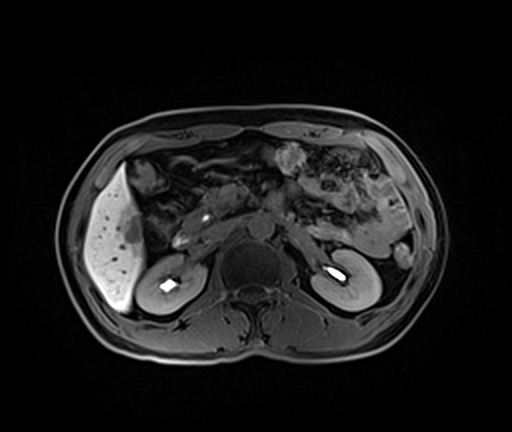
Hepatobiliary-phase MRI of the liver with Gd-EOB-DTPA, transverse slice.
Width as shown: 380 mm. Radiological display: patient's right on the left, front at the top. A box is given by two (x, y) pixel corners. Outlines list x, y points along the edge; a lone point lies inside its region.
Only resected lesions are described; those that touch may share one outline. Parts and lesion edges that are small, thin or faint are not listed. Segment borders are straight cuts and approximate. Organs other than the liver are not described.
Segment V lies at outline (122, 162) (125, 162) (125, 181) (131, 190) (137, 215) (141, 220) (141, 247) (84, 249) (94, 202) (112, 181). Segment VI is seen at outline (104, 248) (141, 250) (141, 267) (131, 288) (129, 305) (123, 311) (108, 303) (92, 279) (84, 259) (84, 250). The hepatic lesion lies at outline (132, 216) (137, 216) (141, 220) (143, 239) (139, 243) (130, 243) (124, 237) (124, 232) (128, 227) (128, 220), lying in segment V, 21 mm across on this slice, darker than the surrounding parenchyma.